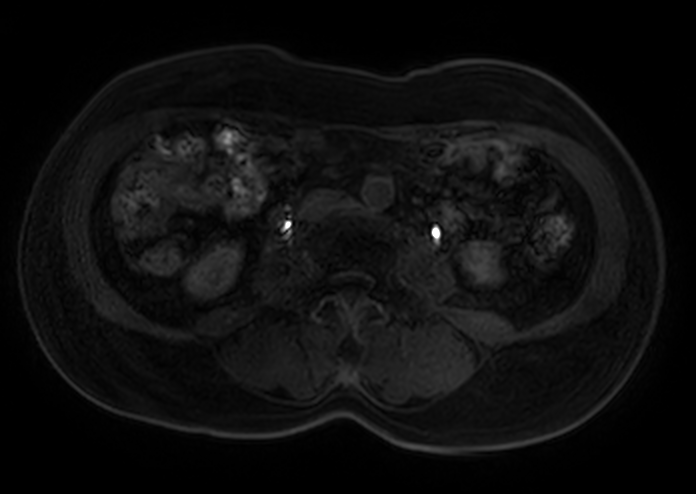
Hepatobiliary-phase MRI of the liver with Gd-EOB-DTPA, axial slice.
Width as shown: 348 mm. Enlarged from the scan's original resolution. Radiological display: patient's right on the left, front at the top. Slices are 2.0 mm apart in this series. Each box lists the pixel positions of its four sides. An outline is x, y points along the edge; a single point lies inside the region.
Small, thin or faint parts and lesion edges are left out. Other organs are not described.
Right paraspinal muscle group: outline (266, 316) (279, 316) (286, 324) (317, 324) (333, 332) (333, 369) (313, 397) (296, 397) (281, 383) (273, 389) (262, 389) (244, 381) (224, 359) (224, 342). The left paraspinal muscle group is seen at outline (364, 320) (375, 320) (384, 326) (403, 322) (408, 328) (420, 320) (449, 322) (465, 338) (473, 356) (473, 369) (437, 395) (410, 395) (403, 403) (388, 401) (364, 373) (370, 357) (370, 344) (362, 337).